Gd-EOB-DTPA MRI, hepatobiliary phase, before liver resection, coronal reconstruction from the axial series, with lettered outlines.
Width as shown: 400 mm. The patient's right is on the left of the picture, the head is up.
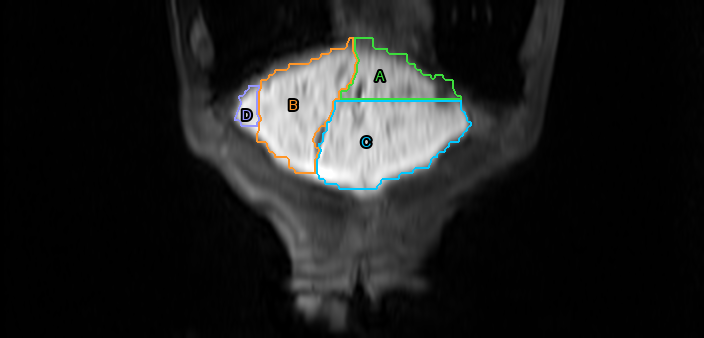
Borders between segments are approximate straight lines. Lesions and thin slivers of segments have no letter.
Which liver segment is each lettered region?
A: segment II
B: segment IV
C: segment III
D: segment VIII